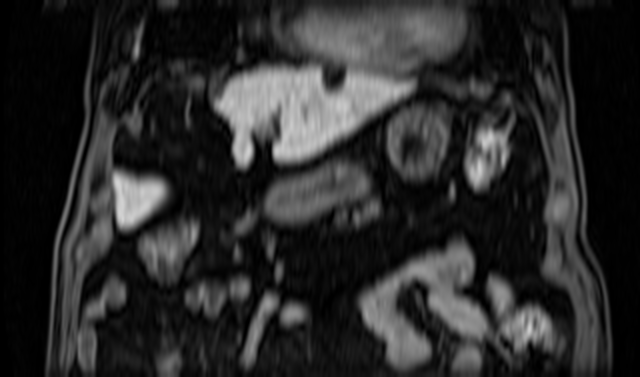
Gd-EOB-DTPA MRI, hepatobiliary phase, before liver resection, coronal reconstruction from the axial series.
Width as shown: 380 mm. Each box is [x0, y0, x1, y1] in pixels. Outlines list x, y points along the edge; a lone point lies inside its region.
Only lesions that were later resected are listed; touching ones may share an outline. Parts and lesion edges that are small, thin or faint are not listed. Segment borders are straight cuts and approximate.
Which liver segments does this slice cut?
Couinaud segments II, III and IV.
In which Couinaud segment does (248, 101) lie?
Couinaud segment IV.
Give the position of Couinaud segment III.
Outline 281,123 365,124 365,128 352,140 339,140 336,146 329,146 324,158 313,158 310,164 275,164 270,157 270,148 272,136 278,134.
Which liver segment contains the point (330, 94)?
Couinaud segment II.